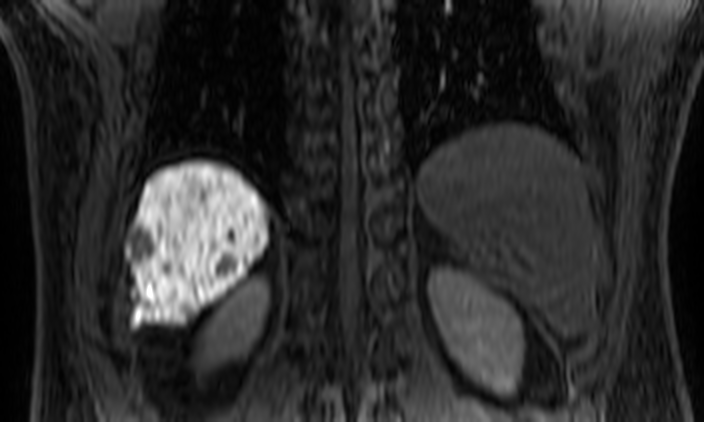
Gd-EOB-DTPA MRI, hepatobiliary phase, before liver resection, coronal reconstruction from the axial series.
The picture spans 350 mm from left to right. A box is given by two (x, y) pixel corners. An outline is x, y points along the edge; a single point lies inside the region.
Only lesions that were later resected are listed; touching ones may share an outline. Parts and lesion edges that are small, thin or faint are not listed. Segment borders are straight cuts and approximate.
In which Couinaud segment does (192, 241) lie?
Segment VI.
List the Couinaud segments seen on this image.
Segments VI and VII.
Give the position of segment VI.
Outline (147, 185) (248, 185) (265, 202) (269, 239) (243, 280) (227, 284) (227, 296) (184, 321) (148, 321) (134, 308) (138, 270) (132, 250) (124, 248) (132, 243) (124, 234) (138, 227).